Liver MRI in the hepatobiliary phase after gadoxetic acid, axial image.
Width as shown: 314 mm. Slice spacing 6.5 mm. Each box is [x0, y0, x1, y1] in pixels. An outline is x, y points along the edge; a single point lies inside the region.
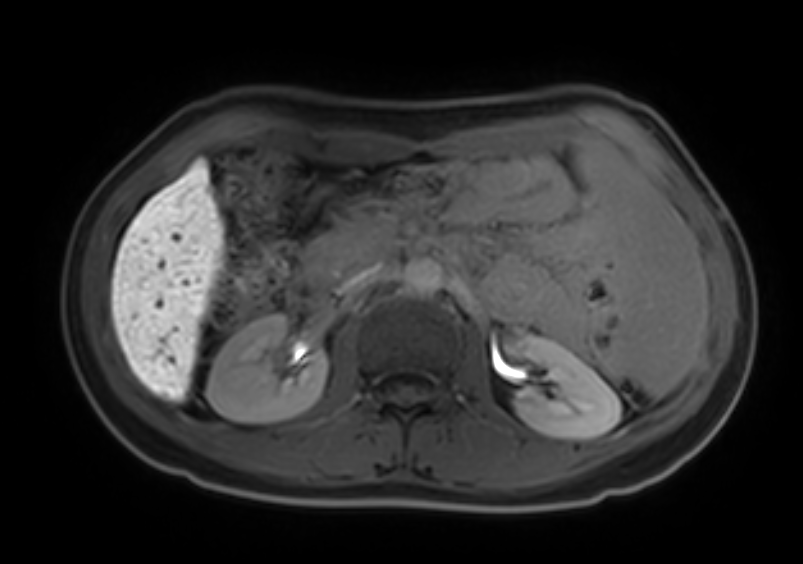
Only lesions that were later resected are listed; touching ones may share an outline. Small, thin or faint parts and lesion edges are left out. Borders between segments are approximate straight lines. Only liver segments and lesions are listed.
Segment V (right anterior section, inferior) occupies [112, 163, 221, 307]. Segment VI (right posterior section, inferior) occupies [112, 308, 203, 397].
No lesion that was later resected is cut by this slice.